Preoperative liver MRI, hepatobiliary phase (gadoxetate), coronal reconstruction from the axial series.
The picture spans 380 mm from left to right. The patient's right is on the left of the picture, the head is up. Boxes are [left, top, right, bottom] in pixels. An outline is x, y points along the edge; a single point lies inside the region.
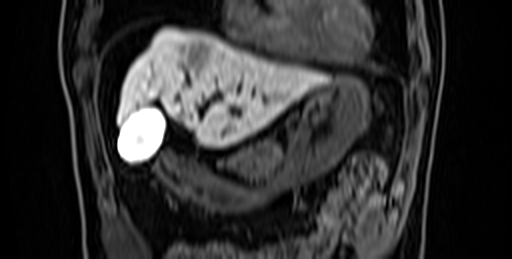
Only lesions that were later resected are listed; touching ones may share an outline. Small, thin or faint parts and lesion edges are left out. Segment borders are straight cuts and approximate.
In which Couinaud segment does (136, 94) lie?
Segment V.
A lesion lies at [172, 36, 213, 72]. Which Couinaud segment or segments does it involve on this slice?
Segment IV.
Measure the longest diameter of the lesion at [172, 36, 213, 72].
About 30 mm.
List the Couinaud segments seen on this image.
Segments II, III, IV, V and VIII.